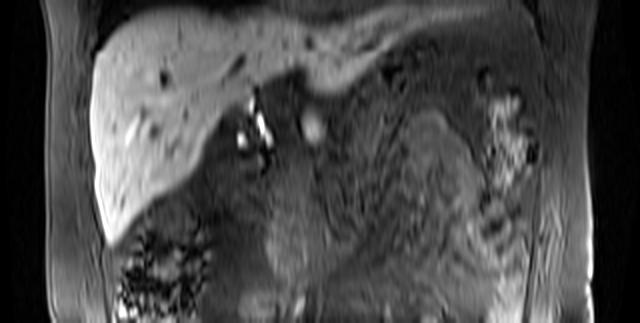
Gadoxetic acid (Gd-EOB-DTPA) enhanced liver MRI, hepatobiliary phase, coronal reformat.
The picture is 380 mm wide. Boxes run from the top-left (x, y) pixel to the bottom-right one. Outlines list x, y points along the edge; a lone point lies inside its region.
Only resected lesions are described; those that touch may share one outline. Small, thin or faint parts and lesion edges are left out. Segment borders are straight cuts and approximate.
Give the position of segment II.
Outline 381,5 452,10 454,15 466,15 467,24 420,25 418,30 405,30 379,50 368,66 290,65 290,21 301,21 309,31 320,31 322,26 356,21 359,15 378,10.
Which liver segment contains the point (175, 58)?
Segment VIII.
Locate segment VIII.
Outline 155,5 200,5 203,10 216,10 218,15 239,16 237,90 235,101 228,107 223,107 220,112 90,112 98,52 104,49 124,21 132,21 141,10 152,10.
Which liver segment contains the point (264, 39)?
Segment IV.
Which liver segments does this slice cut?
Segments II, III, IV, V and VIII.
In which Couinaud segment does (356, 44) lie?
Segment II.